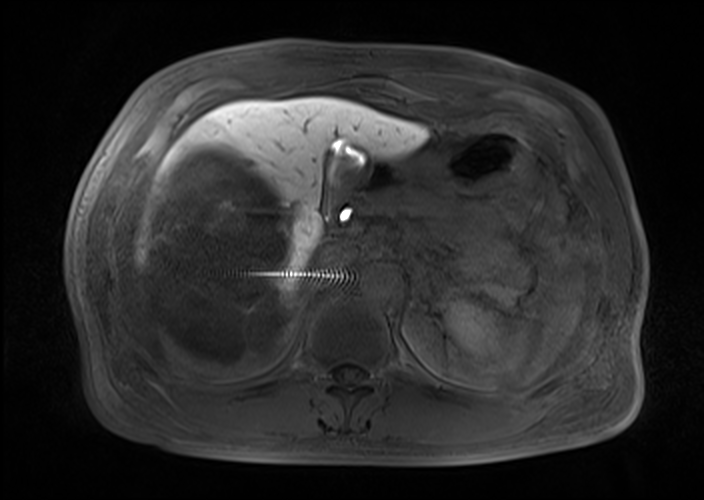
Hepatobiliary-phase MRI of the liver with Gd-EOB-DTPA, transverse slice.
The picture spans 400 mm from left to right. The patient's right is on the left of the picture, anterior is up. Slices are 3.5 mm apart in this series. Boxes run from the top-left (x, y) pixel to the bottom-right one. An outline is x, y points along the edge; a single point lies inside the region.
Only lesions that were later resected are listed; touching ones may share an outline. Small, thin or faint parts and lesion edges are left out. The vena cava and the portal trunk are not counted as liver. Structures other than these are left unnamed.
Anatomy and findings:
- Liver: (132, 96) to (429, 381)
- Spleen: outline 570,282 579,286 577,313 573,314 571,329 565,334 561,347 555,350 551,363 537,377 524,379 522,370 538,349 540,326 544,325 546,310 554,305 562,286
- Lesion: (132, 138) to (295, 377); longest diameter 138 mm here; hypointense to the surrounding liver